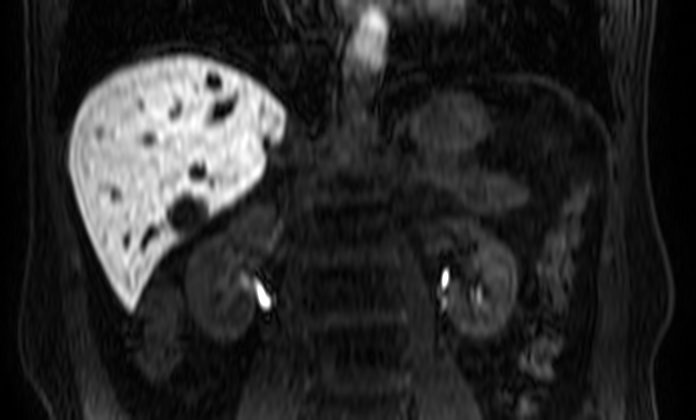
Preoperative liver MRI, hepatobiliary phase (gadoxetate), coronal reformatted image.
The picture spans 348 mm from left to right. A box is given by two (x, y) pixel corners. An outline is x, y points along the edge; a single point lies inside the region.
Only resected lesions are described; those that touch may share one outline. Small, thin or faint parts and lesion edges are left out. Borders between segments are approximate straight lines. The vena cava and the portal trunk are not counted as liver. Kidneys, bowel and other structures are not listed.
{"liver": "outline (163, 52) (214, 56) (217, 64) (230, 64) (243, 76) (264, 80) (261, 86) (279, 97) (287, 122) (281, 125) (281, 146) (267, 149) (265, 174) (253, 181) (255, 186) (177, 239) (170, 251) (163, 251) (133, 310) (125, 311) (76, 202) (68, 141) (78, 109) (95, 84) (102, 84) (117, 68) (146, 64)"}
No resected lesion lies on this slice.